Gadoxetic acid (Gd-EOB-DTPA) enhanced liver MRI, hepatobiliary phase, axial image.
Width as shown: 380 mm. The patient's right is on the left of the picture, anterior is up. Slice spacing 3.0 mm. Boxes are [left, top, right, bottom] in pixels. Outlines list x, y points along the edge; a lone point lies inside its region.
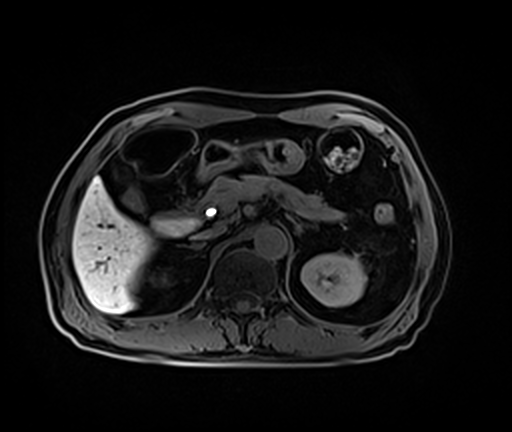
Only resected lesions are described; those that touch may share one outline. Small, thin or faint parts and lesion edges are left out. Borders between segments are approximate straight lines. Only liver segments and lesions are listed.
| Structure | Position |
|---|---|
| segment V (right anterior section, inferior) | outline 94,178 101,180 101,185 113,207 124,218 141,228 141,231 147,236 147,243 122,243 121,241 82,243 81,241 74,241 74,226 78,217 78,210 82,205 86,190 |
| segment VI (right posterior section, inferior) | outline 74,242 121,242 149,246 149,251 137,268 135,279 129,288 129,297 133,302 131,309 123,313 110,313 98,309 88,299 74,265 |